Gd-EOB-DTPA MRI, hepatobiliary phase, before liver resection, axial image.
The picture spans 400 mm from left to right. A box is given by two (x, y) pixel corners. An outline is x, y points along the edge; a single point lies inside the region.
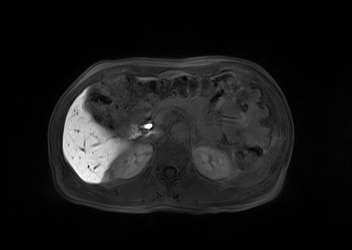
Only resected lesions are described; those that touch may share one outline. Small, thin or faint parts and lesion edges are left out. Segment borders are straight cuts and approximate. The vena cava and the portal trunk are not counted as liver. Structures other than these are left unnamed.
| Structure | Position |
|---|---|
| liver | outline (84, 89) (86, 89) (84, 104) (90, 119) (102, 130) (123, 142) (122, 151) (110, 163) (99, 182) (86, 182) (76, 172) (63, 153) (63, 134) (66, 117) (72, 104) |
| spleen | outline (255, 172) (259, 172) (258, 179) (257, 179) (255, 182) (253, 182) (248, 185) (243, 185) (240, 183) (240, 178) (242, 178) (244, 176) (247, 176) (248, 174) (254, 173) |
| right back muscle group (paraspinal) | (143, 189) |
| left back muscle group (paraspinal) | (196, 191) |
No resected lesion lies on this slice.